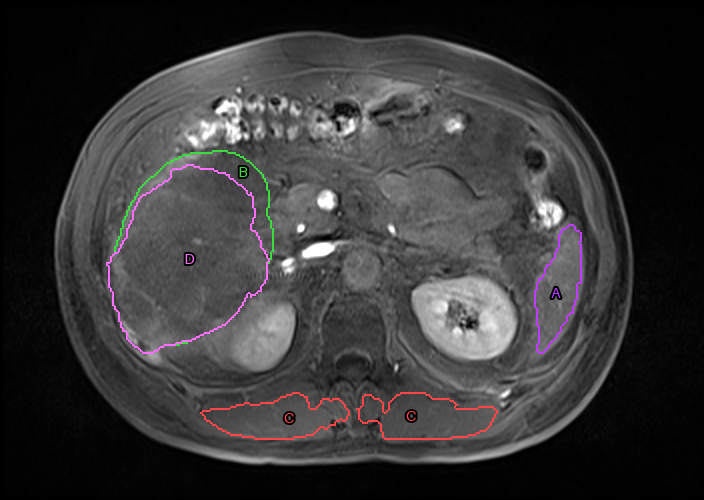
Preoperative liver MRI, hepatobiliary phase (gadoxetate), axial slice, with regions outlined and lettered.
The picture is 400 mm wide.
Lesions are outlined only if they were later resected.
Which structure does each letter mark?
A: spleen
B: liver
C: back muscle group (paraspinal)
D: hepatic lesion (later resected)